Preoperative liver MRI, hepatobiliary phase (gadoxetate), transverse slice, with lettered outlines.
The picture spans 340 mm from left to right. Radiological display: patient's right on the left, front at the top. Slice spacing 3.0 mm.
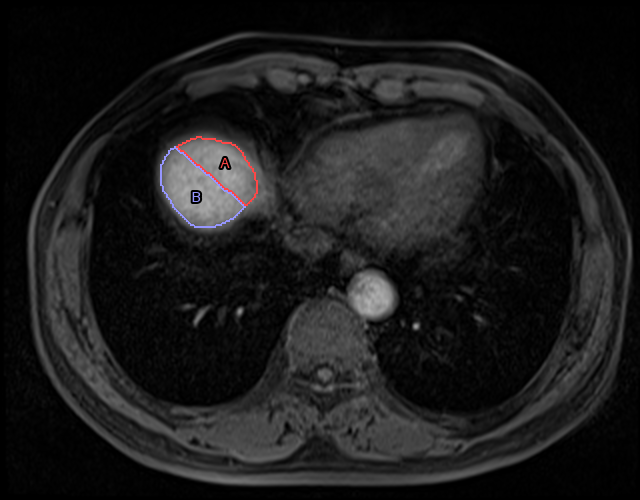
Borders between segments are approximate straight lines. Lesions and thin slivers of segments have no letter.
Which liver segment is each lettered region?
A: S4
B: S8